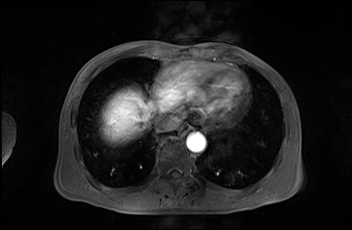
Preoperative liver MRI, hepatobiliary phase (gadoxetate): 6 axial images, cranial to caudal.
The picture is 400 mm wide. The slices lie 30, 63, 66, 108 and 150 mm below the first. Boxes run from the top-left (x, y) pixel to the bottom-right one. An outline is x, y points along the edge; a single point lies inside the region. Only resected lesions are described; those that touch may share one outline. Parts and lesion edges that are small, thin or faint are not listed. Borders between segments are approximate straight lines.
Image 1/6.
Seen here: segments IV, VII and VIII.
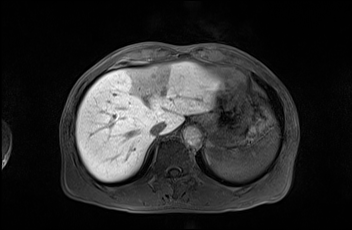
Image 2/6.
Seen here: segments I, II, IV, VII and VIII.
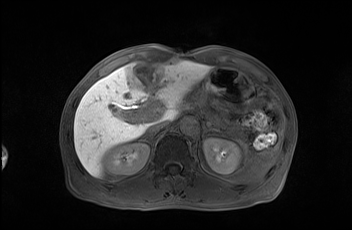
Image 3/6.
Seen here: segments I, III, IV, V and VI. Hepatic lesion at (132, 63) to (157, 87), lying in segment IV, 33 mm across on this slice, hypointense relative to the liver.
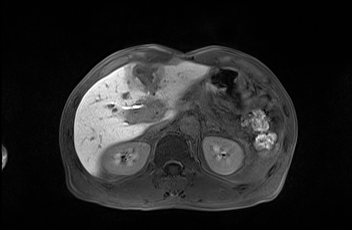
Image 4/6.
Seen here: segments I, III, IV, V and VI. Hepatic lesion at (132, 64) to (157, 85), lying in segment IV, measuring 31 mm on this slice, hypointense to the surrounding liver.
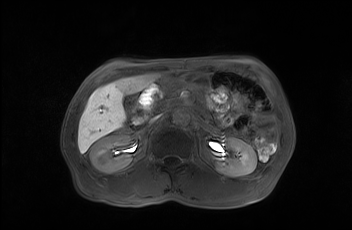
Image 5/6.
Seen here: segments IV, V and VI.
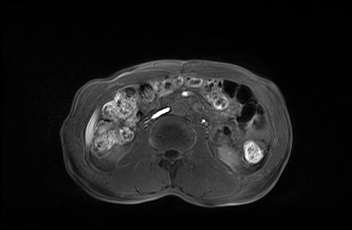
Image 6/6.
Seen here: the liver.
Impression: hepatic lesion in segment IV, up to 33 mm across; later resected. Pathology result on record: intrahepatic cholangiocarcinoma.